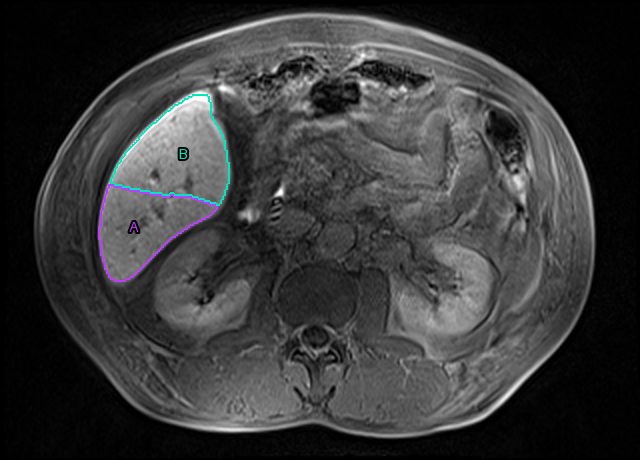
Gd-EOB-DTPA MRI, hepatobiliary phase, before liver resection, axial slice, with regions outlined and lettered.
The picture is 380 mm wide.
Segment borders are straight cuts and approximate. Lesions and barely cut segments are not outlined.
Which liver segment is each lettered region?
A: segment VI
B: segment V